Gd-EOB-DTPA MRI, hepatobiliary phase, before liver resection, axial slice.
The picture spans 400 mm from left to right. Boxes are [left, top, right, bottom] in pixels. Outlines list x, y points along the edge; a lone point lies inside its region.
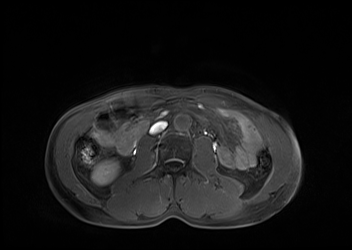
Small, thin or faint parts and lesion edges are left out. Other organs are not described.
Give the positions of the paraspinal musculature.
The right paraspinal musculature is seen at [108, 180, 170, 218]. Left paraspinal musculature: [176, 177, 241, 217].